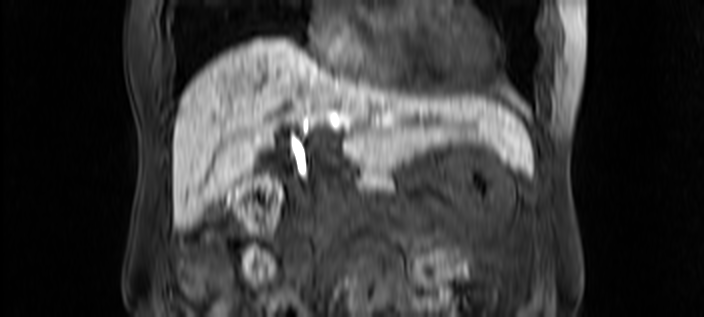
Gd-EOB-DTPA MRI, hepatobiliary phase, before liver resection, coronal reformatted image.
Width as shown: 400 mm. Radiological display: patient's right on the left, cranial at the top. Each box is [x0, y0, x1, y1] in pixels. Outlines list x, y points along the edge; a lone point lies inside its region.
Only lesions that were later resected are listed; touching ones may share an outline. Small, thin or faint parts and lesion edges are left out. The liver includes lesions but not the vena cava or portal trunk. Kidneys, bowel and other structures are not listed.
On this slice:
- Liver: outline 263,37 288,37 331,79 502,106 527,133 533,172 521,173 478,136 459,136 391,163 393,194 359,189 360,165 344,157 342,146 352,122 308,121 279,131 274,147 259,149 263,157 250,173 214,200 197,200 195,215 175,226 172,138 184,91 223,53
No lesion that was later resected is cut by this slice.